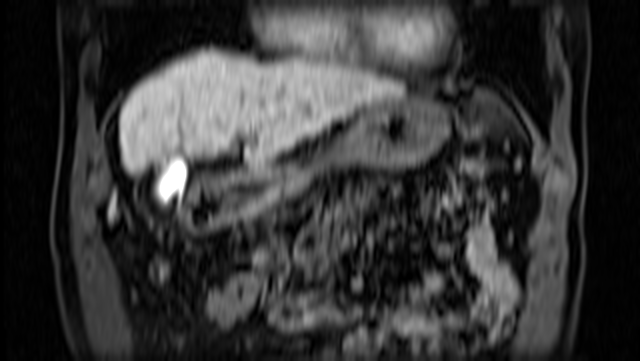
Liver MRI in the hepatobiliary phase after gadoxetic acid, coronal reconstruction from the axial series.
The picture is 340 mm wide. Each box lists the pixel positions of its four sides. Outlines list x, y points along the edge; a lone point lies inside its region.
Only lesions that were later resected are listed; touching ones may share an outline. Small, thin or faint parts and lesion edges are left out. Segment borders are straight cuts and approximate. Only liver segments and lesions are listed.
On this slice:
- Segment II (left lateral section, superior): left=262, top=56, right=403, bottom=123
- Segment III (left lateral section, inferior): outline (257, 124) (323, 124) (323, 128) (316, 134) (303, 134) (286, 151) (277, 151) (262, 168) (253, 168) (246, 162) (246, 148) (256, 139)
- Segment IV (left medial section): left=138, top=51, right=277, bottom=163
- Segment V (right anterior section, inferior): outline (122, 141) (139, 141) (139, 145) (143, 148) (147, 159) (147, 162) (142, 168) (126, 167) (122, 156)
- Segment VIII (right anterior section, superior): left=120, top=85, right=139, bottom=140
No resected lesion lies on this slice.